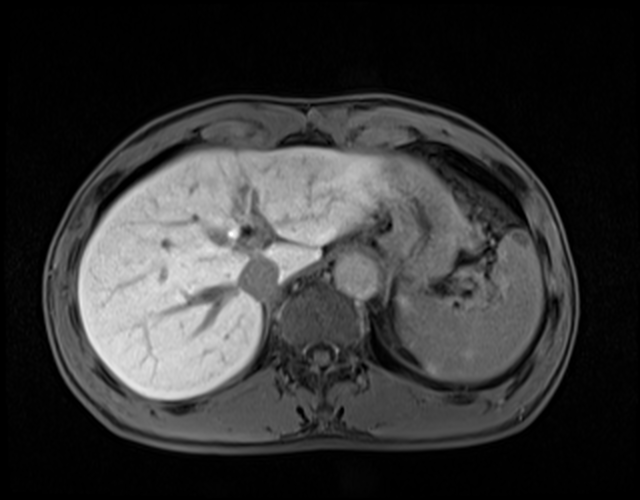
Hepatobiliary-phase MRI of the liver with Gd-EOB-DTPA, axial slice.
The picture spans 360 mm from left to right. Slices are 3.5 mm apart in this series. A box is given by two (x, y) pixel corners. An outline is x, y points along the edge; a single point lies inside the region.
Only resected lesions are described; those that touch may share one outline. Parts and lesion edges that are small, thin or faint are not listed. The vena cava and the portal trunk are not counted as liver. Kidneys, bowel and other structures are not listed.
The liver is seen at (74, 146)-(399, 401). Spleen: outline (512, 234) (531, 242) (541, 282) (541, 317) (523, 353) (481, 377) (432, 371) (400, 333) (394, 305) (398, 292) (405, 290) (426, 314) (452, 320) (491, 310) (502, 295) (496, 266).